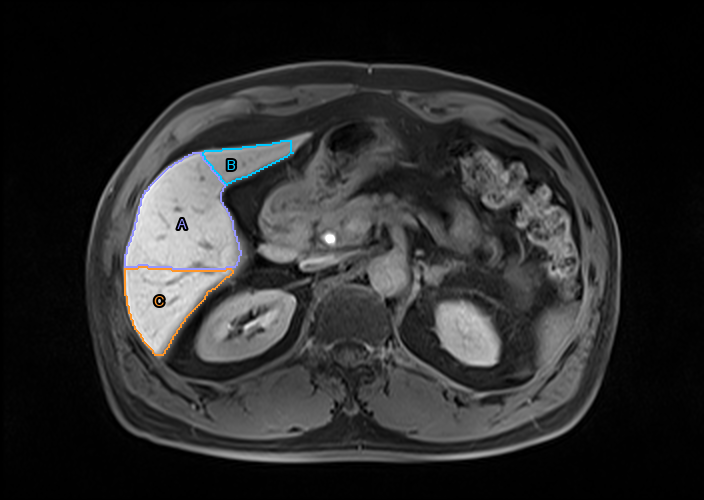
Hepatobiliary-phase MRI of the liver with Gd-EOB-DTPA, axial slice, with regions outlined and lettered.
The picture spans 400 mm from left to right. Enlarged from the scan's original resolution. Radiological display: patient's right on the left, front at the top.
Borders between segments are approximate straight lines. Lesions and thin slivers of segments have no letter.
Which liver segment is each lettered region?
A: S5
B: S4
C: S6